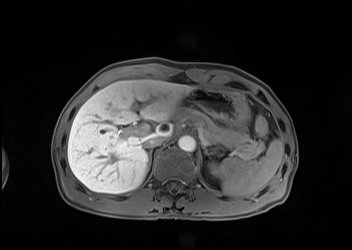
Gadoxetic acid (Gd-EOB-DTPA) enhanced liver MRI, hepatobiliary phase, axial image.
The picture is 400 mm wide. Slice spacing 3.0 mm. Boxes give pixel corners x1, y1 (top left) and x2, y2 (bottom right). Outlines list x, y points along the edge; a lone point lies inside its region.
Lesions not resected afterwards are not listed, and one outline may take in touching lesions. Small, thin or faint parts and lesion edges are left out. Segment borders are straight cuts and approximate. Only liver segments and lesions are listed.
Segment I occupies outline 160,123 171,123 172,124 172,134 167,137 155,136 142,141 143,137 145,137 155,132 155,128. Segment III occupies outline 145,80 192,86 193,89 176,102 164,120 153,120 141,117 141,110 150,104 149,102 143,100. Segment IV: outline 120,81 144,81 142,100 136,98 132,101 130,106 132,112 140,116 140,118 126,124 123,124 89,100 92,96 104,87. Segment V lies at outline 88,101 121,123 122,124 116,126 116,129 140,140 141,142 139,146 69,163 68,142 71,128 79,111. Segment VI occupies outline 140,146 145,151 147,162 141,182 132,190 121,193 94,191 87,188 78,179 70,167 70,163.
No resected lesion lies on this slice.